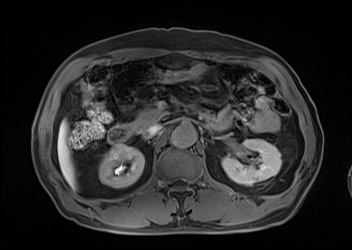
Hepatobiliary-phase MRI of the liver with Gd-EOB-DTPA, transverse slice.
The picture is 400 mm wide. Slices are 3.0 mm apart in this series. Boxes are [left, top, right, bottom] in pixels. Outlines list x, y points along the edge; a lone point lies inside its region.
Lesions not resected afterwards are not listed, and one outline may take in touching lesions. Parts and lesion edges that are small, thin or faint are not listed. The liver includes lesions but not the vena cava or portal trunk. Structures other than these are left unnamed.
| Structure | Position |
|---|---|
| liver | outline 62,123 64,123 65,125 64,141 67,148 68,156 73,169 73,175 74,176 74,186 73,187 71,186 71,185 66,179 61,169 61,166 59,161 58,137 59,136 59,131 |
| right paraspinal muscle group (erector spinae) | outline 150,194 163,195 167,200 174,199 177,202 178,208 175,213 170,214 172,219 169,223 151,221 146,227 128,228 114,226 101,216 102,210 106,207 129,206 135,199 |
| left paraspinal muscle group (erector spinae) | outline 201,192 218,193 238,201 250,200 258,208 258,216 251,222 231,224 220,224 221,222 218,220 210,222 194,220 191,218 192,212 185,210 185,199 187,197 191,197 197,202 |
No lesion that was later resected is cut by this slice.